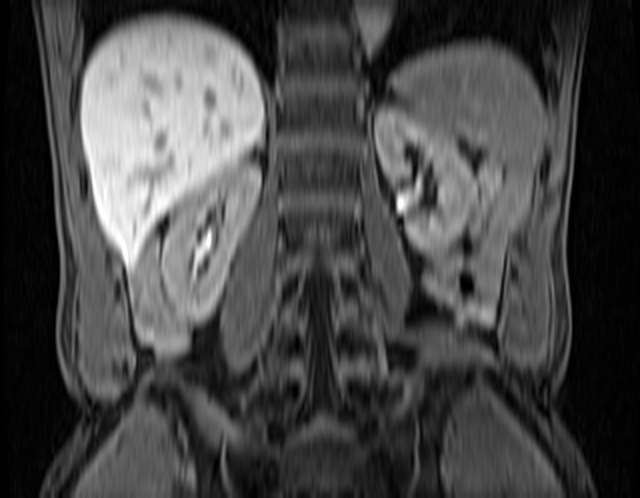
Liver MRI in the hepatobiliary phase after gadoxetic acid, coronal reconstruction from the axial series.
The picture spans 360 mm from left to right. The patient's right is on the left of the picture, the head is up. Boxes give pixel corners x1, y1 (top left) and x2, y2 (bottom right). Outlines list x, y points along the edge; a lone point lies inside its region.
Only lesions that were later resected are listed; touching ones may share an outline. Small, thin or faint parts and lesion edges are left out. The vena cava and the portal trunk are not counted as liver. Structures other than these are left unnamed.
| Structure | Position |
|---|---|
| liver | outline 161,12 172,12 175,19 196,19 211,31 222,31 251,57 261,88 263,135 248,155 239,155 224,173 217,173 214,180 207,180 194,192 185,192 153,225 139,266 123,267 120,256 108,247 94,210 78,122 78,94 84,63 103,37 129,19 158,19 |
| spleen | outline 441,44 496,44 523,63 545,119 530,173 509,173 508,163 490,154 492,144 457,130 454,117 429,117 416,110 416,99 398,98 390,76 |